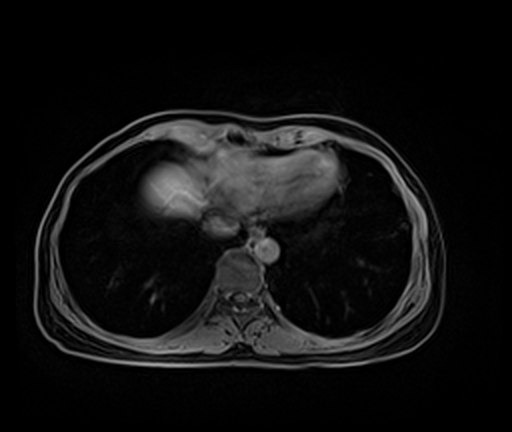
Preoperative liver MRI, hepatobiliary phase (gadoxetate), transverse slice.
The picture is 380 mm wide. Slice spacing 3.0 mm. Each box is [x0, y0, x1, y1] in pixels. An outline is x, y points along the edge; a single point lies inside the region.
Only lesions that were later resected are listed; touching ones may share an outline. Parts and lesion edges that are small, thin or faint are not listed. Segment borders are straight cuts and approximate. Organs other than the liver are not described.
Segment IV (left medial section) is seen at outline 164,168 179,168 193,180 195,201 189,209 178,209 150,189 150,178. Segment VIII (right anterior section, superior) is seen at outline 150,190 151,190 154,194 157,194 160,198 163,198 166,202 169,202 172,206 175,206 177,209 168,209 167,207 162,207 161,205 156,205 156,204 154,203 151,199 150,199.
No lesion that was later resected is cut by this slice.